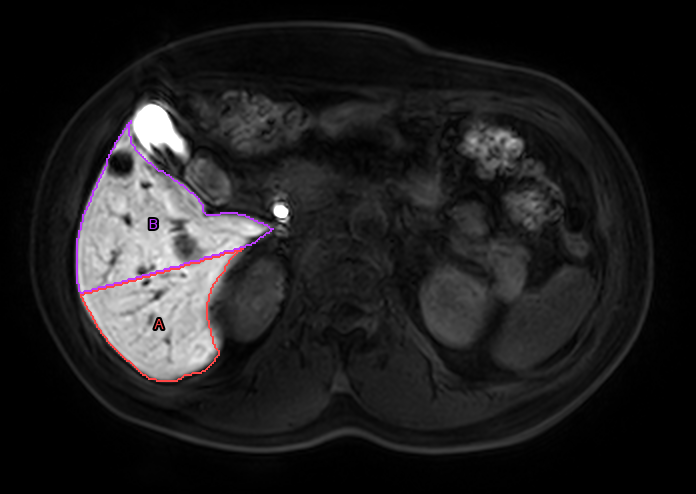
Hepatobiliary-phase MRI of the liver with Gd-EOB-DTPA, axial image, with lettered outlines.
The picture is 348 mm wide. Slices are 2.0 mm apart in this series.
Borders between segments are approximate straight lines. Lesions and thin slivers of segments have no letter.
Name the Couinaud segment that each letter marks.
A: segment 6
B: segment 5